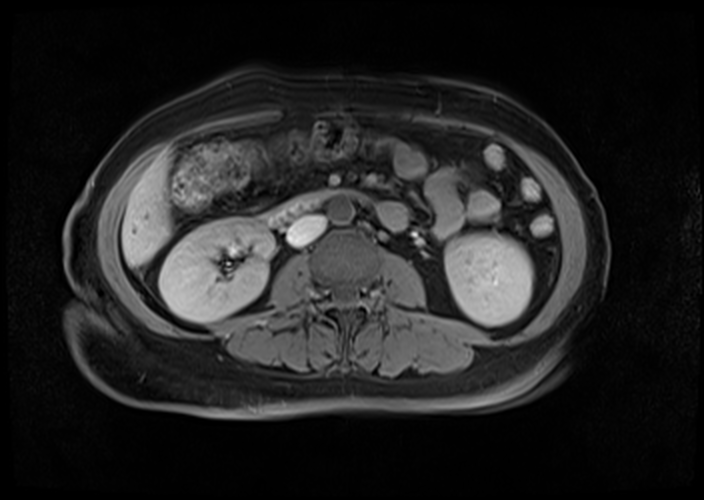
Liver MRI in the hepatobiliary phase after gadoxetic acid, axial image.
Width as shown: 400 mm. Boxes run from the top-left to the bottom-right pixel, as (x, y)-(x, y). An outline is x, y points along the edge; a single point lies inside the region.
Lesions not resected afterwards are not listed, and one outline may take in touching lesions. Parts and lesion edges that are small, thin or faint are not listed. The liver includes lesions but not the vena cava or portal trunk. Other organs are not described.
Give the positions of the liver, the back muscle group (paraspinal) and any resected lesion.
The liver occupies (122, 146)-(175, 263). The right back muscle group (paraspinal) occupies (228, 318)-(333, 371). The left back muscle group (paraspinal) occupies (354, 314)-(469, 375).
No resected lesion lies on this slice.